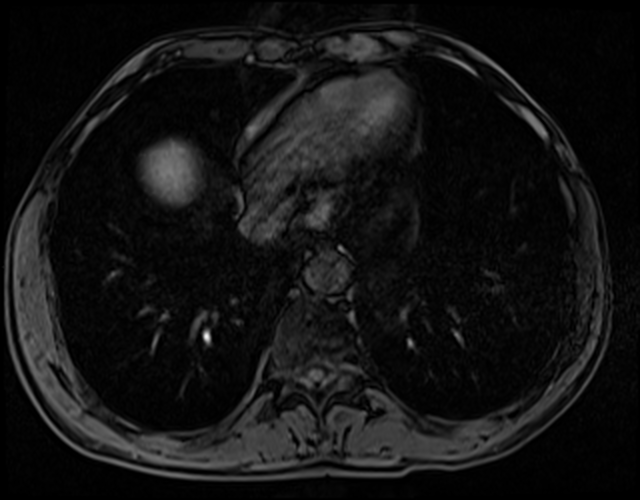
Preoperative liver MRI, hepatobiliary phase (gadoxetate), axial slice.
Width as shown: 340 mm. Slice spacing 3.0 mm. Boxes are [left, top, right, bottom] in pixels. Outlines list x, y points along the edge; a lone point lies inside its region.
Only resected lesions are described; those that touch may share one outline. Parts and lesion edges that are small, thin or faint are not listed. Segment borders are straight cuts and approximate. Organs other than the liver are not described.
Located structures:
- Segment IV: outline 170,144 179,146 189,160 189,181 185,185 150,161 156,150
- Segment VIII: outline 150,162 155,164 158,168 161,168 164,172 167,172 172,178 175,178 180,184 185,186 181,197 168,197 152,183 150,172 148,171 148,164
This slice passes through no resected lesion.